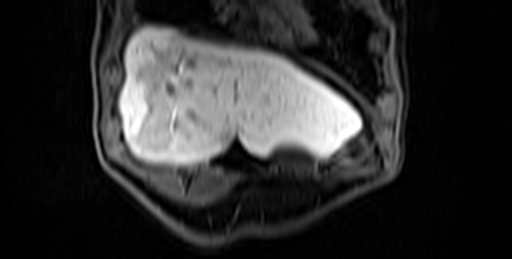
Hepatobiliary-phase MRI of the liver with Gd-EOB-DTPA, coronal reformatted image.
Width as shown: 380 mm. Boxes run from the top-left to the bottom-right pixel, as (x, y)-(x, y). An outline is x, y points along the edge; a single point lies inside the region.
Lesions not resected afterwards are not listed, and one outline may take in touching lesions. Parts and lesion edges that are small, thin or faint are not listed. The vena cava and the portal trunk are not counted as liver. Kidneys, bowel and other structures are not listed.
{"liver": "outline (143, 24) (172, 24) (171, 31) (180, 36) (285, 57) (359, 110) (357, 136) (330, 157) (307, 157) (307, 149) (255, 157) (237, 133) (226, 149) (198, 165) (161, 165) (141, 157) (128, 148) (118, 90) (130, 75) (124, 45)"}